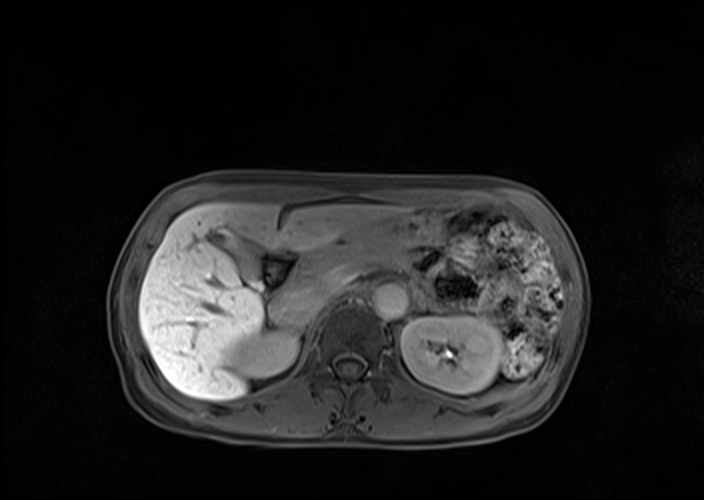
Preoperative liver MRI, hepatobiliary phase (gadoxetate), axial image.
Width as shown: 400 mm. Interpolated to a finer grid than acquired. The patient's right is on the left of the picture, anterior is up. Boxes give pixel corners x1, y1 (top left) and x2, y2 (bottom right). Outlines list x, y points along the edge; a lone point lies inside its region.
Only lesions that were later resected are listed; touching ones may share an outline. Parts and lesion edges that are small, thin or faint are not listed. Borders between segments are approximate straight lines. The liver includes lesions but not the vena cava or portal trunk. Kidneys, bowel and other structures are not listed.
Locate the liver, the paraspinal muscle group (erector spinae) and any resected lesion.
The liver is seen at outline 198,204 279,208 278,232 296,208 367,204 399,206 401,211 309,251 287,247 270,251 231,227 207,232 207,241 233,262 239,281 259,296 263,308 259,327 223,348 223,369 245,382 245,395 212,401 176,389 162,373 140,331 140,296 150,262 170,226. The right paraspinal muscle group (erector spinae) lies at (294, 411). The left paraspinal muscle group (erector spinae) lies at x1=354 y1=388 x2=485 y2=435.
No resected lesion lies on this slice.